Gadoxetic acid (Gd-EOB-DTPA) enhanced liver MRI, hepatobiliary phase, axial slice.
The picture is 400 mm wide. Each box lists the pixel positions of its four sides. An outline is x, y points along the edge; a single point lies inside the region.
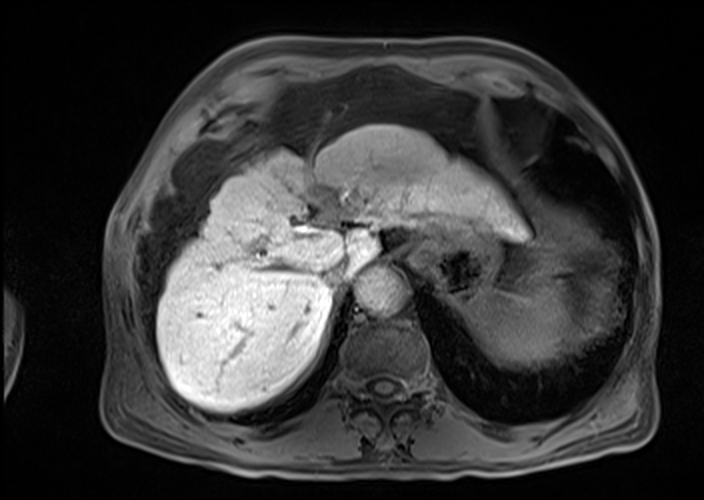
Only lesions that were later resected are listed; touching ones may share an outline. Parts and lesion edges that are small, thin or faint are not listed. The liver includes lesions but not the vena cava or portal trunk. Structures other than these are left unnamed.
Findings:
- Liver: outline (364, 126) (399, 126) (427, 136) (450, 160) (489, 180) (529, 235) (520, 241) (493, 229) (380, 227) (371, 233) (381, 251) (353, 279) (344, 279) (345, 255) (317, 272) (331, 305) (313, 357) (281, 391) (231, 411) (184, 397) (160, 355) (158, 306) (172, 266) (202, 235) (212, 200) (230, 178) (280, 152) (313, 166) (324, 148)
- Spleen: left=476, top=296, right=563, bottom=357
No resected lesion lies on this slice.